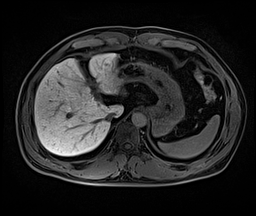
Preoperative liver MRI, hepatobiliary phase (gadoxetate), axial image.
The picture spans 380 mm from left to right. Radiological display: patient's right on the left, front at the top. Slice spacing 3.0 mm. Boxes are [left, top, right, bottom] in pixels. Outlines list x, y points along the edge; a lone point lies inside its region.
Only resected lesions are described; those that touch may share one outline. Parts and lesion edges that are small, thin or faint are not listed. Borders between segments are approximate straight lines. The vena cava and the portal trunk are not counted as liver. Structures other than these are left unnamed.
The liver is seen at [34, 58, 123, 155] and [89, 53, 119, 93]. The spleen is seen at outline 216,115 219,116 216,134 213,140 200,152 192,156 181,156 171,154 160,147 158,143 159,142 163,144 175,144 187,140 188,138 197,136 204,130 209,121.